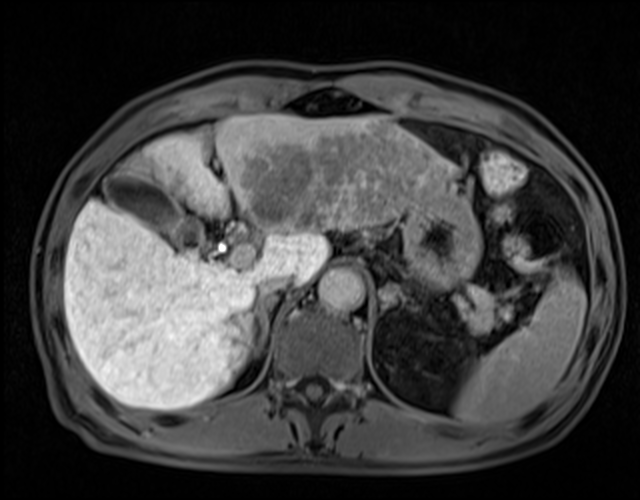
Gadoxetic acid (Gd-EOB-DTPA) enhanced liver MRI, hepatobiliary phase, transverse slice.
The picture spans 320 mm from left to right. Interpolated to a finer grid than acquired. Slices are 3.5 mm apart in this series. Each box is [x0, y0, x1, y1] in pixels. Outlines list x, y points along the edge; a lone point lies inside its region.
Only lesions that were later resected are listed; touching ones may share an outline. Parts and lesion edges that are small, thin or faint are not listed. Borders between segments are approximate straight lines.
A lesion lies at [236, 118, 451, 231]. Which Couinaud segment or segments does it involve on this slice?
Couinaud segment III.
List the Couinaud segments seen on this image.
Couinaud segments I, III, IV, V and VI.
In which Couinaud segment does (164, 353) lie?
Couinaud segment VI.
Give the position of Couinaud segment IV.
Outline 198,126 213,128 211,167 229,188 231,221 210,221 184,205 153,175 128,171 118,165 126,154 152,140.
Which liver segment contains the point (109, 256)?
Couinaud segment V.
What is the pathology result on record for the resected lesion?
Hepatocellular carcinoma.